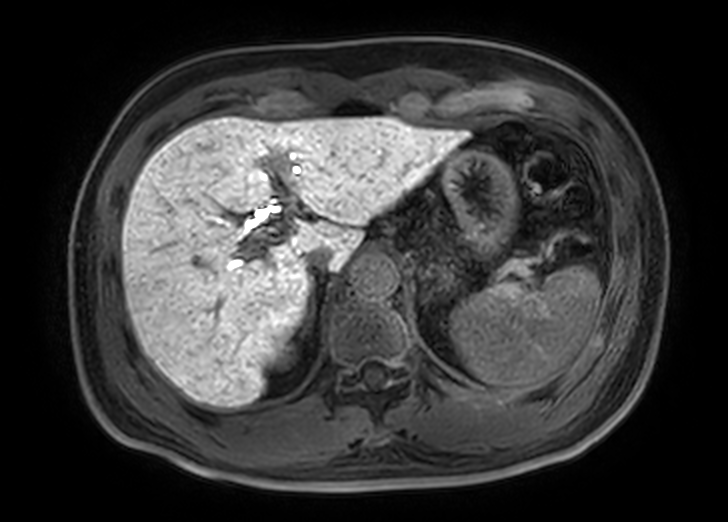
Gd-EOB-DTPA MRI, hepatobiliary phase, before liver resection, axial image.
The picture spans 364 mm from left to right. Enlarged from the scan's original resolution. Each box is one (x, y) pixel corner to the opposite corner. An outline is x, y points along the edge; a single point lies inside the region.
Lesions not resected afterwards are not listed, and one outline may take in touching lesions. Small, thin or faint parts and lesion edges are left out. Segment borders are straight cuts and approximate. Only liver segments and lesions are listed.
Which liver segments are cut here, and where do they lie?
Segment I is seen at (341, 241). Segment III lies at (350, 168). Segment IV lies at (228, 150). Segment V lies at (174, 223). Segment VI is seen at (211, 331).
No lesion that was later resected is cut by this slice.